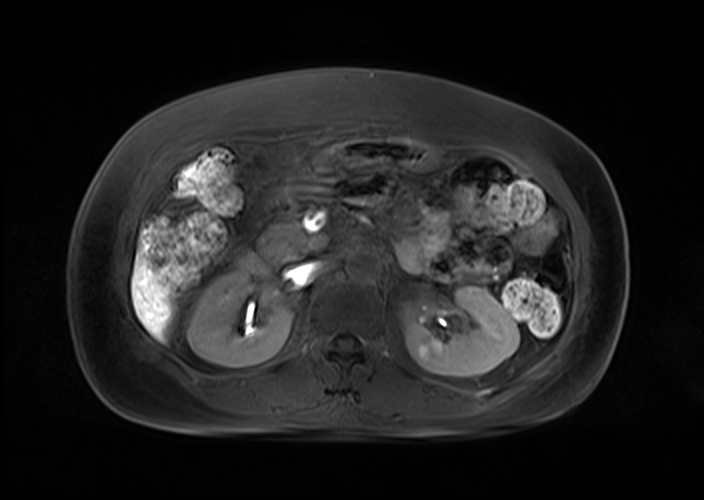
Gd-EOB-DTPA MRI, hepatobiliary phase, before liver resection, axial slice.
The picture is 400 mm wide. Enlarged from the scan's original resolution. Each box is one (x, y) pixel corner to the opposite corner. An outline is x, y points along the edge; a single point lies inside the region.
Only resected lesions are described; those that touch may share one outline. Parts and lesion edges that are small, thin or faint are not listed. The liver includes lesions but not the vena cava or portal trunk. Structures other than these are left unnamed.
The liver is seen at outline 136,252 149,262 155,279 171,300 171,325 167,332 167,345 158,343 142,325 130,299 130,280. The right back muscle group (paraspinal) lies at (300, 386). The left back muscle group (paraspinal) is seen at (387, 393).